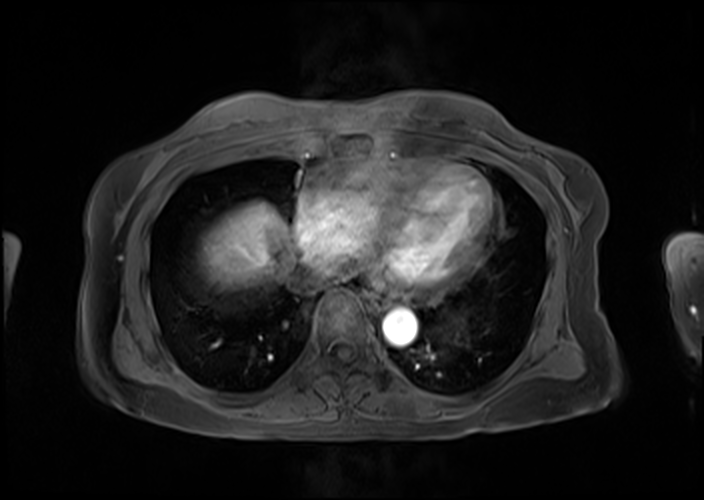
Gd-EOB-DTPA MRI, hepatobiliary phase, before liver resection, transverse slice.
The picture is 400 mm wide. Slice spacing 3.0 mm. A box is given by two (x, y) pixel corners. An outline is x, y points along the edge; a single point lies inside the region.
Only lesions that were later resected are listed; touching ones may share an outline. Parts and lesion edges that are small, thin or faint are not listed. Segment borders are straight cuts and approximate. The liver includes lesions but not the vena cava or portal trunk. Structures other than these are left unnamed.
The liver lies at (202, 204)-(279, 287).
No resected lesion lies on this slice.